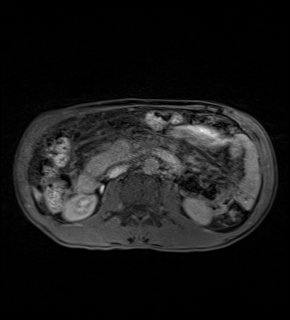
Gd-EOB-DTPA MRI, hepatobiliary phase, before liver resection, transverse slice.
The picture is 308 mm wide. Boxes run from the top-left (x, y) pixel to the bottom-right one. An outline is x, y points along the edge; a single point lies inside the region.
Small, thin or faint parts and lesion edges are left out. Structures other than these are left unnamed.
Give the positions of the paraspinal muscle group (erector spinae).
The right paraspinal muscle group (erector spinae) is seen at (110, 231). The left paraspinal muscle group (erector spinae) lies at (168, 234).